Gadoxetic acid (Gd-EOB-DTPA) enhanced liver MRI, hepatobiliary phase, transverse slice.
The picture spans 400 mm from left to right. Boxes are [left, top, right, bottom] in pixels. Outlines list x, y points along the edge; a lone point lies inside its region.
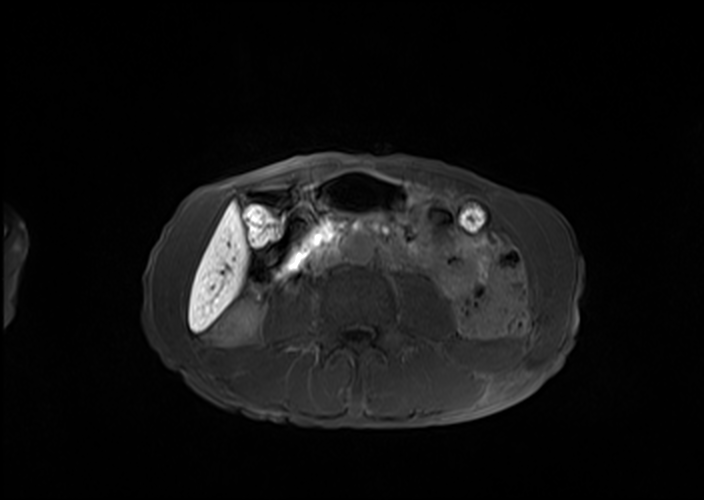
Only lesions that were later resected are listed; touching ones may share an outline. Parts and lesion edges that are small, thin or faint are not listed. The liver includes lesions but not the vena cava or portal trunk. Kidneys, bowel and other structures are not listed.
The liver is seen at [190, 202, 245, 329]. Right paraspinal musculature: (288, 380). Left paraspinal musculature: [366, 348, 479, 415].
This slice passes through no resected lesion.